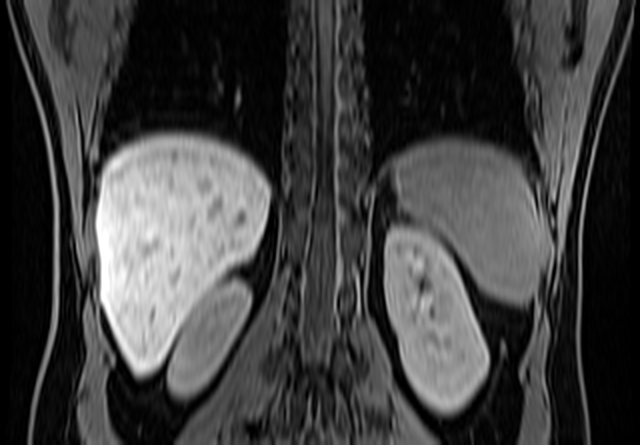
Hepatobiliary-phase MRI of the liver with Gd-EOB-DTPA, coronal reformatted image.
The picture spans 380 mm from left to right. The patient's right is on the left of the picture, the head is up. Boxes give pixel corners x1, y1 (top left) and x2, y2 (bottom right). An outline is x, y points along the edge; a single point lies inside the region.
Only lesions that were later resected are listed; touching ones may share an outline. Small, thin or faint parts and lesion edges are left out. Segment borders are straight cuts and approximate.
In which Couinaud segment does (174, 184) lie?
Segment VII (right posterior section, superior).
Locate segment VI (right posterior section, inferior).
Outline 98,238 259,238 259,241 250,257 244,262 235,262 201,294 185,314 157,367 150,373 135,373 122,352 102,302 102,259.
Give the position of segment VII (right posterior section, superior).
Outline 153,131 196,131 199,137 213,137 215,142 225,142 227,147 233,147 235,152 240,152 252,162 269,188 269,205 261,236 98,237 96,218 104,168 128,142 150,137.
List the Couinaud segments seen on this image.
Segments VI and VII.